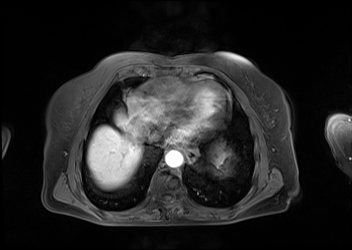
Preoperative liver MRI, hepatobiliary phase (gadoxetate): 6 axial slices through the liver, ordered from head to feet.
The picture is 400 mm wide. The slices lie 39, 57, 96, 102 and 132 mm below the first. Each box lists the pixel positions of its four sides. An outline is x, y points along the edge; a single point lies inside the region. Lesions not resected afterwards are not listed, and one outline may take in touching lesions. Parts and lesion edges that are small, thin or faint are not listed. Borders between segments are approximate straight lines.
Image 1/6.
Cuts segments VII and VIII.
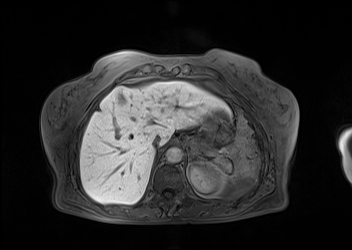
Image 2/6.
Cuts segments I, II, IV, VII and VIII.
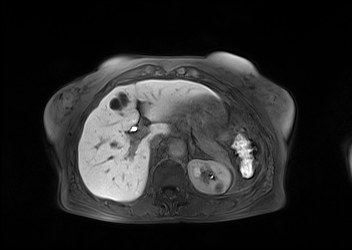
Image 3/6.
Cuts segments I, III, IV, V and VI.
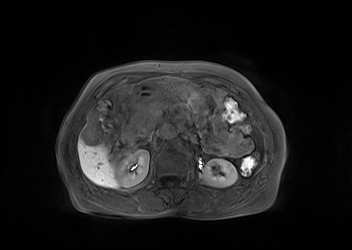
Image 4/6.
Cuts the liver. Lesion at left=80, top=123, right=101, bottom=146, measuring 28 mm on this slice, hypointense relative to the liver.
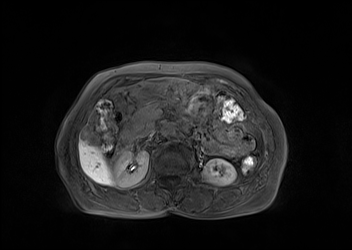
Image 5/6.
Cuts the liver. Lesion at left=80, top=126, right=100, bottom=146, longest diameter 26 mm here, hypointense relative to the liver.
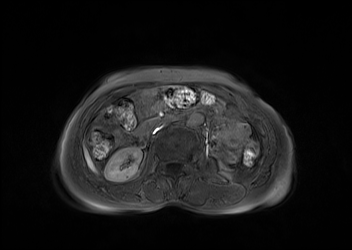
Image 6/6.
Cuts the liver.
Impression: lesion, up to 28 mm across; later resected. Histology of the resected specimen: hepatocellular carcinoma. Non-tumoral liver on pathology: fibrosis or cirrhosis.